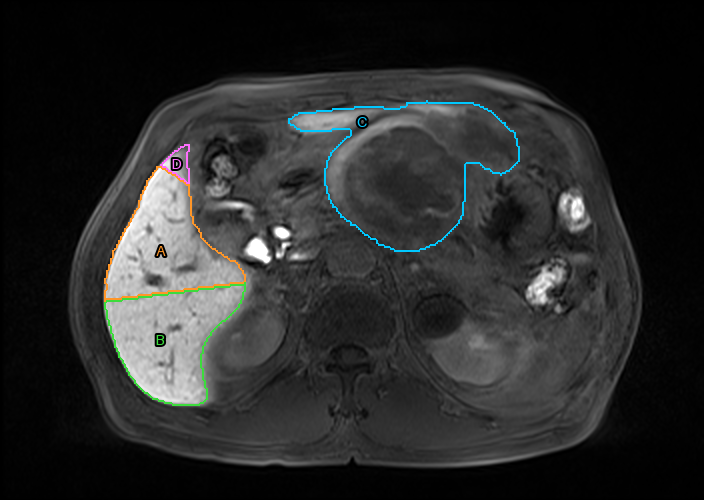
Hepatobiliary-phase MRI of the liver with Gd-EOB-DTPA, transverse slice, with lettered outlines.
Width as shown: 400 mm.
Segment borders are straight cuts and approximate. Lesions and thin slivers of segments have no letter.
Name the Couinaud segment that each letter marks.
A: segment V (right anterior section, inferior)
B: segment VI (right posterior section, inferior)
C: segment III (left lateral section, inferior)
D: segment IV (left medial section)